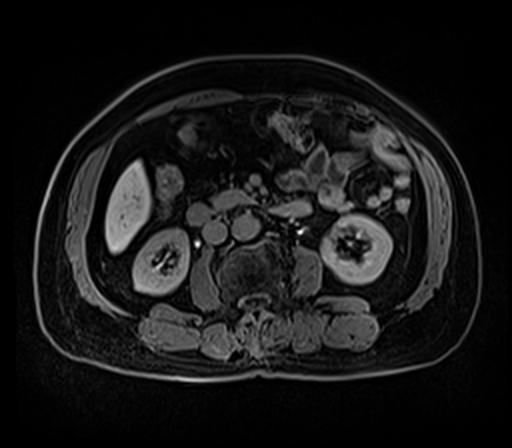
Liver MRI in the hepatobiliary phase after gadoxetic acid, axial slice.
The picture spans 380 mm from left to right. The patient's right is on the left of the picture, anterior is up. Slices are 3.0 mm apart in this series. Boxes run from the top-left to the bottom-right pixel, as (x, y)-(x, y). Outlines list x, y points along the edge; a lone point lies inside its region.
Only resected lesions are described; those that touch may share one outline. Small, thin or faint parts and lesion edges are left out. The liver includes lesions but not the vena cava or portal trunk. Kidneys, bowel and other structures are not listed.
The liver occupies (106, 162)-(149, 251). Right paraspinal musculature: (136, 320)-(251, 359). The left paraspinal musculature lies at (266, 312)-(379, 353).
This slice passes through no resected lesion.